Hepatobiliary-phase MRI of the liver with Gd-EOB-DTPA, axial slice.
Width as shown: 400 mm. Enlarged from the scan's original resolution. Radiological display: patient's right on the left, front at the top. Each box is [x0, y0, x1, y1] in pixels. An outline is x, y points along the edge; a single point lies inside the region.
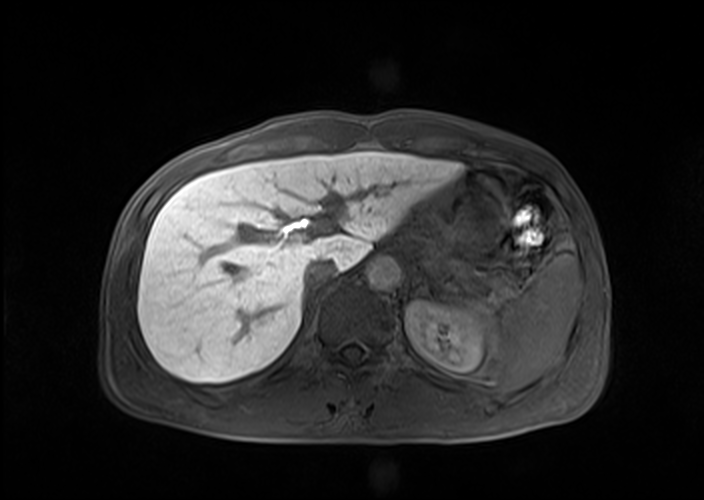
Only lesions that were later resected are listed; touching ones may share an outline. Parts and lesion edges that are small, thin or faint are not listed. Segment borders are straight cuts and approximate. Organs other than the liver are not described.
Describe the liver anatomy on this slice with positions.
Segment I occupies outline 340,232 367,240 373,246 373,249 361,261 341,273 331,259 306,263 304,257 304,244 306,242 311,242 320,236 323,238. Segment II: outline 348,152 385,152 453,160 463,164 465,171 459,179 416,201 387,237 368,241 340,229 338,223 334,156. Segment IV: outline 300,154 333,156 333,189 337,196 339,229 311,241 298,237 222,171 232,164. Segment VII lies at outline 144,256 162,260 171,258 301,284 301,323 285,349 263,369 227,381 190,381 178,377 152,357 140,331 138,284. Segment VIII lies at outline 212,170 221,170 305,242 303,257 307,269 301,283 171,257 162,259 144,255 146,236 164,200 184,182.
No lesion that was later resected is cut by this slice.